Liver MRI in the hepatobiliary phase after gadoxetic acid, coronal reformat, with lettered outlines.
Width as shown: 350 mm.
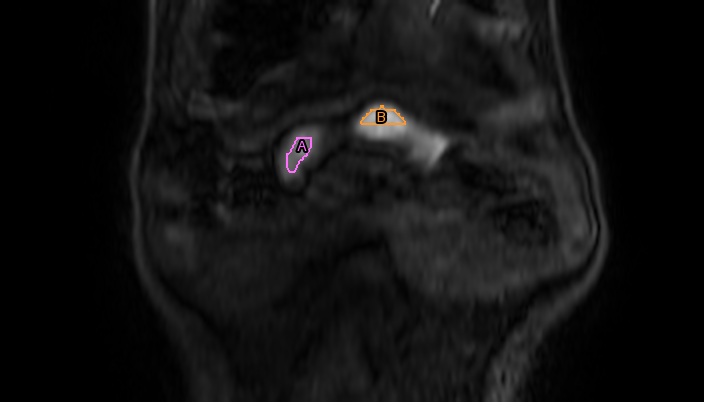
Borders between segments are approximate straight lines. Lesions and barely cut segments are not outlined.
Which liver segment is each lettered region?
A: segment III (left lateral section, inferior)
B: segment II (left lateral section, superior)